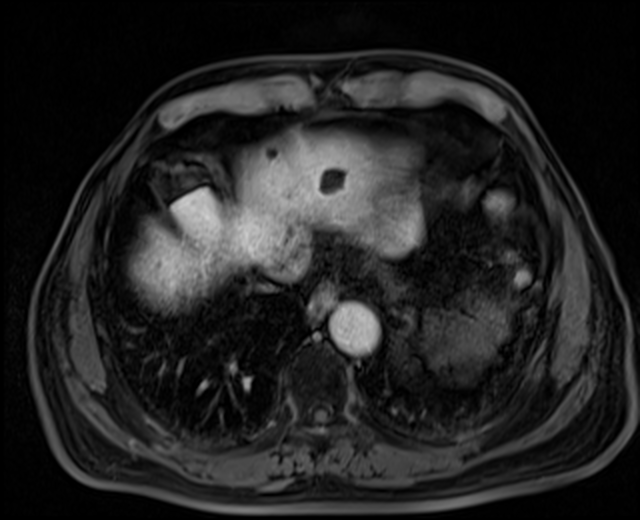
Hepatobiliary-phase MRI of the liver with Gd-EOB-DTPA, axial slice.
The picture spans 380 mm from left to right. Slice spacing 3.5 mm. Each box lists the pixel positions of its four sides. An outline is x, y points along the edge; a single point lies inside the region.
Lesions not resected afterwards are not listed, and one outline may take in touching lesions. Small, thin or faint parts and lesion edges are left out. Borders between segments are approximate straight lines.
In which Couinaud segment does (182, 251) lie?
Segment 8.
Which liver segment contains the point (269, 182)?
Segment 4.
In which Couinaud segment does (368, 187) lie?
Segment 2.
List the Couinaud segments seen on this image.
Segments 2, 4, 7 and 8.